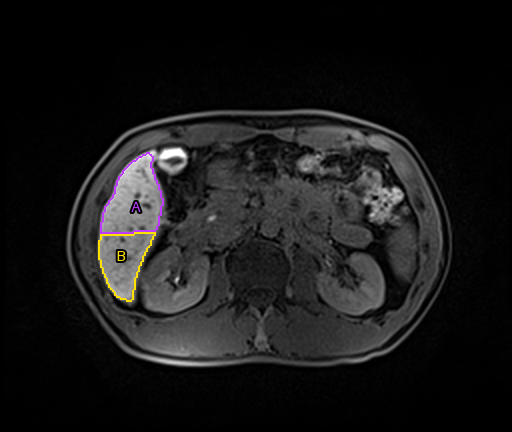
Hepatobiliary-phase MRI of the liver with Gd-EOB-DTPA, axial image, with regions outlined and lettered.
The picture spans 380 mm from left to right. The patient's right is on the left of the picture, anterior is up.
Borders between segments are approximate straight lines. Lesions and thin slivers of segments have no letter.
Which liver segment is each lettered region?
A: segment V (right anterior section, inferior)
B: segment VI (right posterior section, inferior)